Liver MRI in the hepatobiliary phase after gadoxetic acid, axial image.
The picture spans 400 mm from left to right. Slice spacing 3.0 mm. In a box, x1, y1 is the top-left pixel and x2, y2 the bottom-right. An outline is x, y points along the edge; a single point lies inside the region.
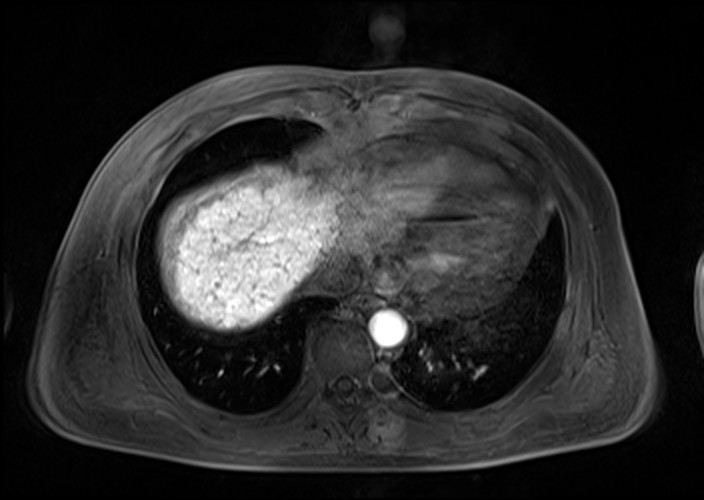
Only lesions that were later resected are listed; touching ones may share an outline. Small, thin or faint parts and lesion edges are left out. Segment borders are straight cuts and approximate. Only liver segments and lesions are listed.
On this slice:
- Segment 2: outline 316,190 335,190 343,198 343,203 337,212 339,216 339,235 337,241 325,255 320,255 316,220 314,219 314,208 312,207 312,198
- Segment 4: outline 284,182 309,184 321,256 313,269 214,205 246,188
- Segment 7: outline 274,292 289,293 283,305 277,311 274,311 263,321 249,327 212,325 203,317 196,315 188,307 188,304 194,302 227,300 228,298 273,294
- Segment 8: outline 206,206 219,208 307,266 307,275 289,291 188,303 176,281 174,250 178,236